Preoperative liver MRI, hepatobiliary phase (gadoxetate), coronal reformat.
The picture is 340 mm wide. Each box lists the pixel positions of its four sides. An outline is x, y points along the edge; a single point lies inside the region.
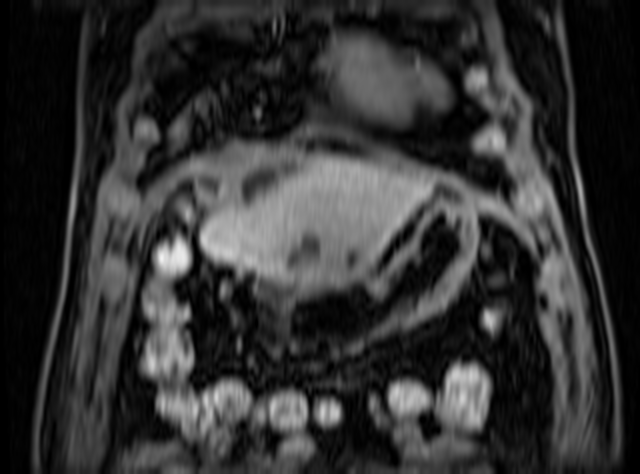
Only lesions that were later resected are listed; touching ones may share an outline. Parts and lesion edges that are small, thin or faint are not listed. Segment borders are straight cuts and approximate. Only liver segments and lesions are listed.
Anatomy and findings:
- Segment 2: left=248, top=151, right=389, bottom=170
- Segment 3: left=196, top=171, right=431, bottom=282
- Lesion: left=238, top=158, right=301, bottom=210; located in segment 3, extending into segment 2; measuring 38 mm on this slice; hypointense relative to the liver